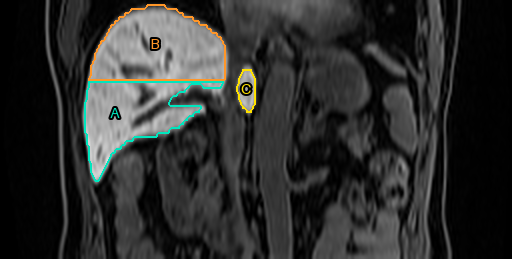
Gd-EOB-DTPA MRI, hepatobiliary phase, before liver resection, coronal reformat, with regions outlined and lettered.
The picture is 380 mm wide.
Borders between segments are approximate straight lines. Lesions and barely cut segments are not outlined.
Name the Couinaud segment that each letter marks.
A: segment V (right anterior section, inferior)
B: segment VIII (right anterior section, superior)
C: segment I (caudate lobe)